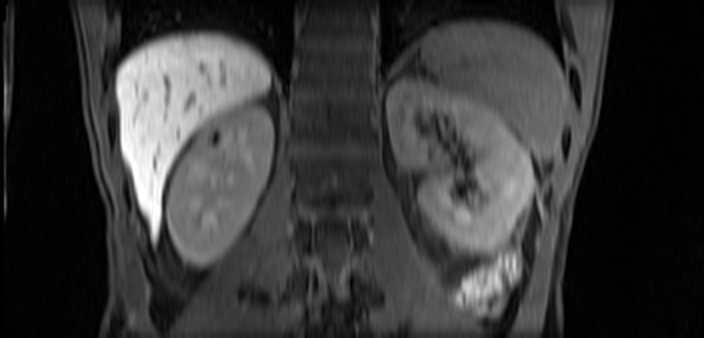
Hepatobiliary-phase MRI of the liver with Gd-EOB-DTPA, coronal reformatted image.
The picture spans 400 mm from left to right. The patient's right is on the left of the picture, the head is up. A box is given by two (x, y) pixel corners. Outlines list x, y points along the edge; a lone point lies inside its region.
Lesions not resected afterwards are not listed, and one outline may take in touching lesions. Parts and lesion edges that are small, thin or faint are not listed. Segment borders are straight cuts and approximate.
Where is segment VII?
Outline (169, 32) (228, 32) (235, 42) (240, 42) (243, 48) (251, 48) (267, 64) (267, 93) (251, 99) (248, 105) (235, 105) (232, 110) (119, 110) (116, 70) (136, 48) (144, 48) (147, 42) (158, 42).
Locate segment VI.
Outline (120, 111) (219, 111) (189, 133) (189, 141) (183, 143) (171, 165) (161, 191) (161, 225) (156, 237) (148, 230) (150, 223) (138, 204) (132, 175) (120, 151).
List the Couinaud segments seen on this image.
Segments VI and VII.
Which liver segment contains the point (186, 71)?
Segment VII.
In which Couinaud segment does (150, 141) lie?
Segment VI.